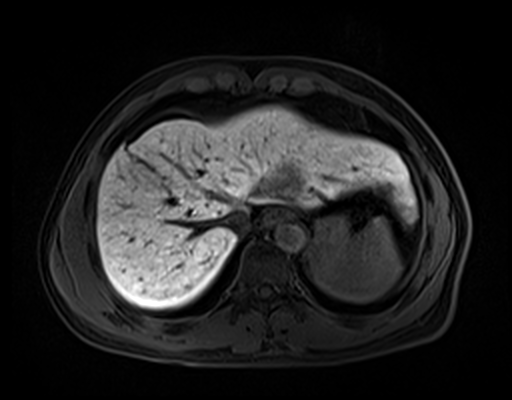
Liver MRI in the hepatobiliary phase after gadoxetic acid, axial image.
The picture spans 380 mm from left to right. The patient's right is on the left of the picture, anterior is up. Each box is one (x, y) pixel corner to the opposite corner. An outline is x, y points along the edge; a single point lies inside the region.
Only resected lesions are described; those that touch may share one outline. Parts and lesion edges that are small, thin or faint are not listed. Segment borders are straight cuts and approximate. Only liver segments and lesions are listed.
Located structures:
- Segment 2: (224, 108) to (415, 221)
- Segment 4: outline 170,120 191,120 204,126 223,124 235,148 245,192 243,201 226,203 217,197 204,195 130,149 144,132
- Segment 7: (100, 228) to (235, 307)
- Segment 8: outline 120,148 129,148 140,158 188,188 204,196 217,198 229,204 231,209 219,217 203,221 172,221 174,226 181,229 159,239 100,249 98,192 104,170
- Focal liver lesion: (260, 162) to (303, 199); in segment 2; measuring 33 mm on this slice; darker than the surrounding parenchyma